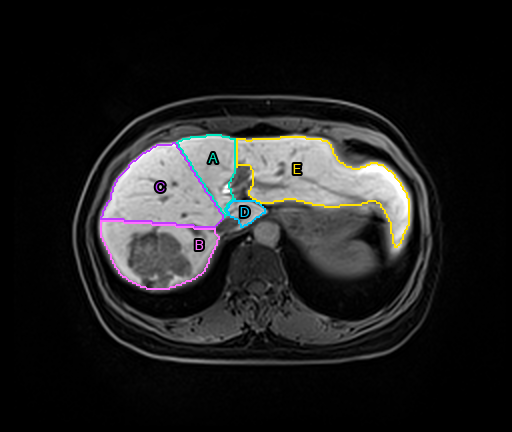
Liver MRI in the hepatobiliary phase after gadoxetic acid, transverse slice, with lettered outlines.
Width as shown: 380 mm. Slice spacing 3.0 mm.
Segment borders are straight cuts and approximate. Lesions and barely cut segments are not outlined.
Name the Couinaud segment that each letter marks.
A: segment IV
B: segment VII
C: segment VIII
D: segment I
E: segment III